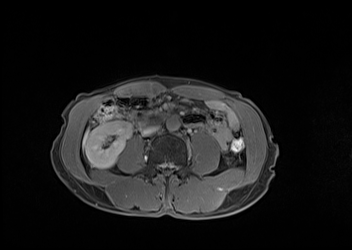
Gd-EOB-DTPA MRI, hepatobiliary phase, before liver resection, axial slice.
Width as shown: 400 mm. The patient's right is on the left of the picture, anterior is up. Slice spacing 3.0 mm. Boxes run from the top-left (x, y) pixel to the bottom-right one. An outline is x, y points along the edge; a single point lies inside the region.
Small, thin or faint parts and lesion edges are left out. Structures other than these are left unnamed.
{"right back muscle group (paraspinal)": "(106, 180) to (163, 211)", "left back muscle group (paraspinal)": "(172, 178) to (222, 213)"}